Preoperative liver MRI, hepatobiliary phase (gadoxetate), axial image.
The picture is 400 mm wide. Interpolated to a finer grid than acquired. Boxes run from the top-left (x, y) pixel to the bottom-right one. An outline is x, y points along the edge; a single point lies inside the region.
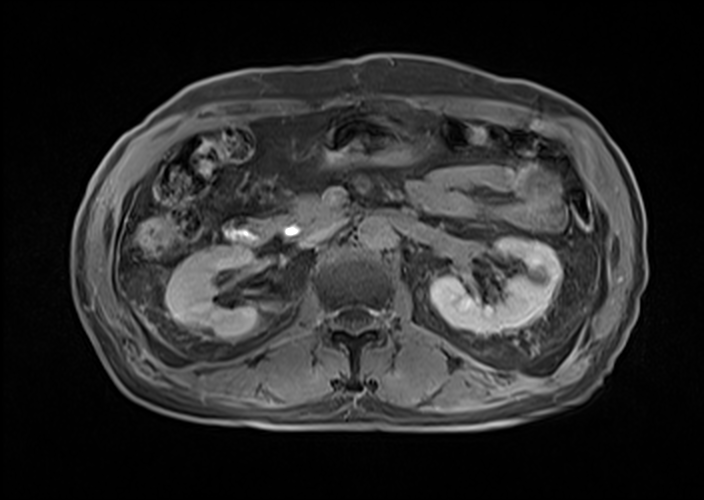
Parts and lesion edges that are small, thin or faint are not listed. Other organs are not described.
{"right paraspinal musculature": "outline 304,342 314,370 322,348 345,360 347,375 341,381 332,377 331,391 288,405 260,389 259,405 240,405 208,387 208,378 218,372 255,372 276,352", "left paraspinal musculature": "outline 408,346 443,356 450,374 481,374 497,395 463,409 434,409 432,400 441,389 409,409 390,403 378,395 373,379 366,381 362,358 385,348 393,376"}